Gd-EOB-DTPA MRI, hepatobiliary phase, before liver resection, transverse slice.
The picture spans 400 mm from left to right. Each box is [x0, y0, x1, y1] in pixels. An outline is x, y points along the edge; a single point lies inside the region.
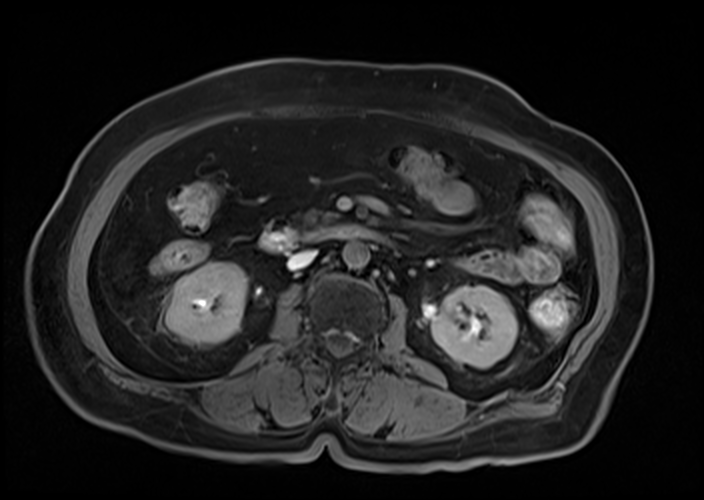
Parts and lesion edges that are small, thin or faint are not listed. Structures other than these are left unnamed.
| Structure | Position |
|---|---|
| right paraspinal muscle group | [202, 364, 321, 429] |
| left paraspinal muscle group | [342, 374, 465, 441] |